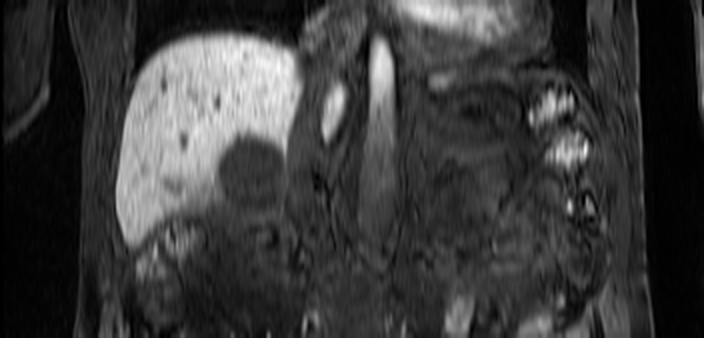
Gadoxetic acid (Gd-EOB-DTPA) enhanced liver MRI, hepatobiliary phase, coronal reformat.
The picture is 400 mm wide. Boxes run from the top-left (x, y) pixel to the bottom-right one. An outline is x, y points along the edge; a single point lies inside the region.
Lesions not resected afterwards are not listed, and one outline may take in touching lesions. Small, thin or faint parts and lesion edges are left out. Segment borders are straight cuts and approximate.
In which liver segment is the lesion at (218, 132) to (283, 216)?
Segment V.
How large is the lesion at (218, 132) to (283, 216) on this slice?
About 50 mm.
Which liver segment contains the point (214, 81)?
Segment VIII (right anterior section, superior).
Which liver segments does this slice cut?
Segments I, V and VIII.